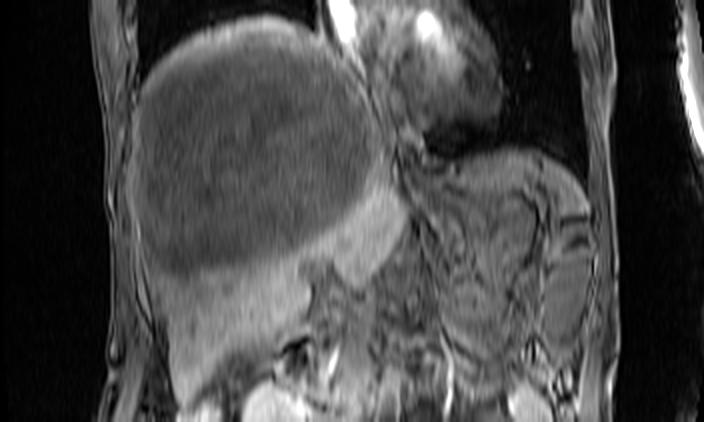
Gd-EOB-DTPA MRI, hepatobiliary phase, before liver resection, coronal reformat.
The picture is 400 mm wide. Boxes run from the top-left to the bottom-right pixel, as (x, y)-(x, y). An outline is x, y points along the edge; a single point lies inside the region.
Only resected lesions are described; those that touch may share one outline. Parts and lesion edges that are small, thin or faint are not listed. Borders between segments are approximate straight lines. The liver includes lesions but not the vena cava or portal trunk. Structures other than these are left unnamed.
The liver is seen at outline (241, 16) (284, 16) (333, 48) (365, 91) (383, 143) (385, 172) (377, 183) (390, 185) (403, 201) (407, 225) (379, 278) (362, 289) (343, 284) (332, 263) (307, 268) (311, 304) (301, 330) (274, 347) (237, 352) (213, 370) (188, 405) (179, 405) (168, 357) (170, 317) (132, 241) (126, 183) (132, 112) (150, 69) (173, 47) (203, 26) and point (512, 171). Spleen: outline (571, 253) (578, 253) (585, 259) (585, 288) (581, 291) (573, 346) (565, 349) (566, 358) (557, 358) (546, 341) (550, 333) (546, 330) (544, 307) (550, 275). The lesion lies at outline (233, 26) (300, 26) (313, 53) (347, 69) (373, 122) (367, 130) (379, 133) (375, 183) (338, 226) (255, 268) (230, 300) (171, 305) (138, 251) (140, 106) (162, 69) (199, 42) (222, 42), in segment VIII, measuring 174 mm on this slice, hypointense to the surrounding liver.